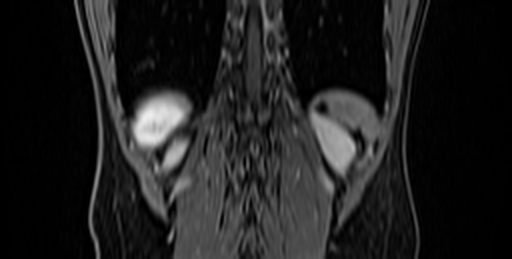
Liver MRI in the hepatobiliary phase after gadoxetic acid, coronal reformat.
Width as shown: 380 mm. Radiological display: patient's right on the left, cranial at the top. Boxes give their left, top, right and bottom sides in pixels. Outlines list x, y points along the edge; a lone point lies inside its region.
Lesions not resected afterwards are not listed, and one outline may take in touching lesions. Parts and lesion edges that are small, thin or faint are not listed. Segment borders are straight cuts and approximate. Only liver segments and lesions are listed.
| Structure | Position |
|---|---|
| Couinaud segment VI | outline (147, 105) (176, 105) (181, 110) (177, 124) (156, 145) (143, 145) (136, 136) (138, 118) |
| Couinaud segment VII | outline (155, 97) (170, 97) (175, 104) (148, 104) |